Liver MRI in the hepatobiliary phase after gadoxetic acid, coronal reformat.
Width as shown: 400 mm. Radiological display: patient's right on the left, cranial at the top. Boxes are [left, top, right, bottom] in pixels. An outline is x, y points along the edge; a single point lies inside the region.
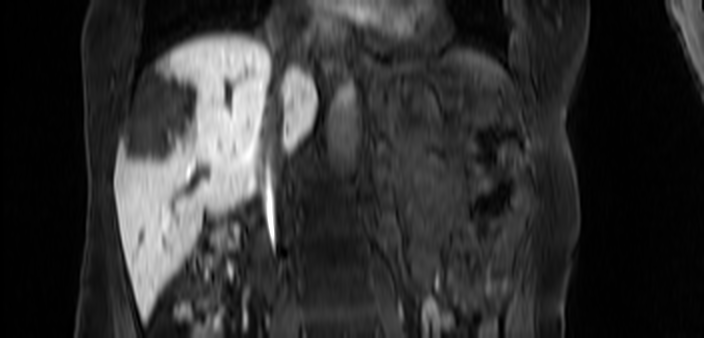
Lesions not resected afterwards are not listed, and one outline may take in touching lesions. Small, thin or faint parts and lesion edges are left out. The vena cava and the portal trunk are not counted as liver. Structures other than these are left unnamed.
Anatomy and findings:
- Liver: outline 203,32 238,32 241,37 262,42 269,54 271,72 255,149 261,162 251,170 255,194 248,200 237,200 224,216 203,212 195,246 165,281 149,320 141,321 114,194 122,107 132,104 145,69 168,48 and outline 291,63 298,63 303,74 311,75 317,91 317,109 313,117 313,130 305,133 292,152 285,152 282,146 282,85 286,83 284,70 288,69
- Lesion: outline 155,63 171,74 195,80 195,125 187,128 195,141 176,142 165,154 168,163 155,163 152,157 145,157 142,163 133,163 124,151 124,117 128,107 136,104 146,70 152,69; longest diameter 59 mm here; darker than the surrounding parenchyma